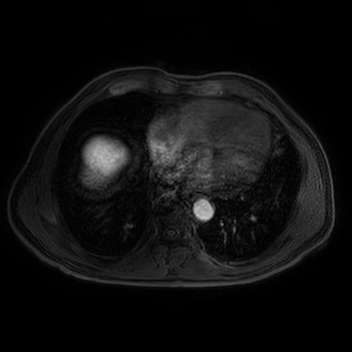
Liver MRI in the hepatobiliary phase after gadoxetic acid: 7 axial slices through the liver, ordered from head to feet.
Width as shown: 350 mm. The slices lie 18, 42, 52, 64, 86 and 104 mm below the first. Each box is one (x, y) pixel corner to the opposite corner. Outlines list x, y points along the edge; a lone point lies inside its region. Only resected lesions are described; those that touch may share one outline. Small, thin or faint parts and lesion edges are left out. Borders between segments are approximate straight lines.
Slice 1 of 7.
Seen here: S4 and S8.
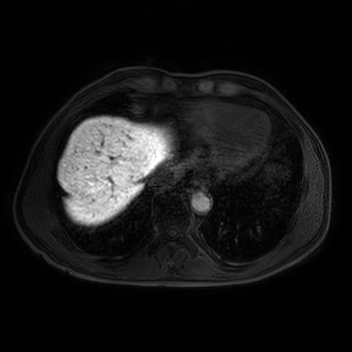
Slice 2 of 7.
Seen here: S2, S4, S7 and S8.
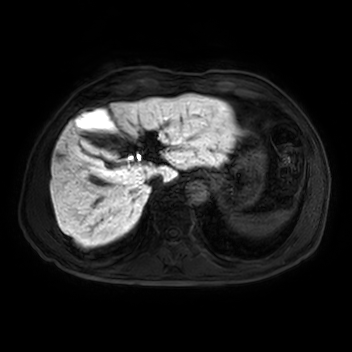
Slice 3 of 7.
Seen here: S1, S3, S4, S7 and S8. Liver lesion at (54, 150) to (66, 162), in S8, 14 mm across on this slice, darker than the surrounding parenchyma.
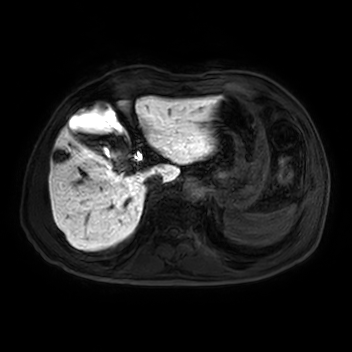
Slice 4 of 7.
Seen here: S1, S3, S5 and S6. Liver lesion at (51, 147) to (71, 165), lying in S5, longest diameter 21 mm here, hypointense to the surrounding liver.
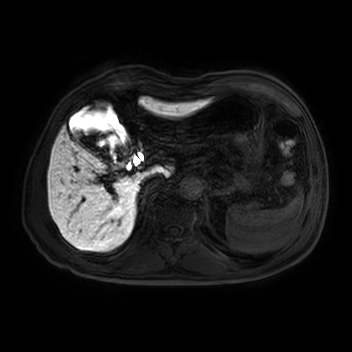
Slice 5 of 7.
Seen here: S1, S3, S5 and S6.
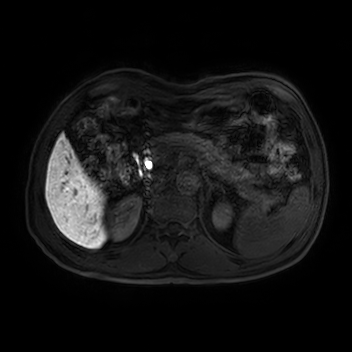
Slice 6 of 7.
Seen here: S5 and S6.
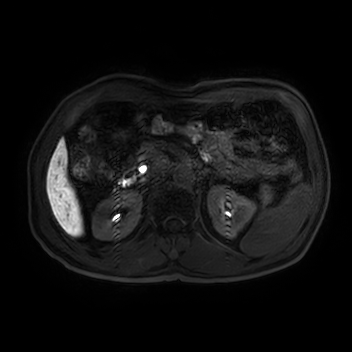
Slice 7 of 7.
Seen here: the liver.
Overall: liver lesion in S5, up to 21 mm across; later resected. Pathology result on record: hepatocellular carcinoma. Pathology of the surrounding liver: fibrosis or cirrhosis.